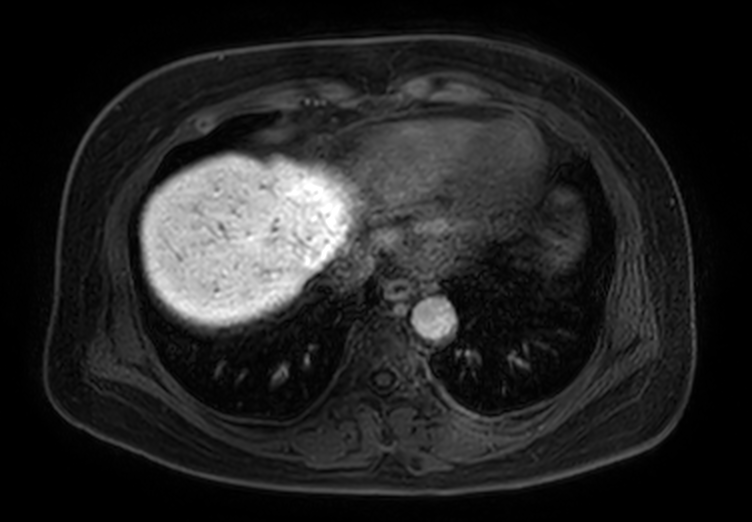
Hepatobiliary-phase MRI of the liver with Gd-EOB-DTPA, axial slice.
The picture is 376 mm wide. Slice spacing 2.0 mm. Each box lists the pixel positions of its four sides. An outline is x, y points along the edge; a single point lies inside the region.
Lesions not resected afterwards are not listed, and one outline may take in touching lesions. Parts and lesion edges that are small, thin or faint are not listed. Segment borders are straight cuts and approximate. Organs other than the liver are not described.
{"Couinaud segment IV": "outline (230, 154) (258, 162) (285, 158) (331, 176) (341, 186) (347, 214) (343, 237) (335, 249) (324, 255) (310, 245) (232, 167) (224, 157)", "Couinaud segment VII": "left=150, top=278, right=303, bottom=323", "Couinaud segment VIII": "outline (220, 156) (284, 222) (325, 256) (305, 279) (148, 275) (142, 220) (150, 198) (174, 176)"}
No lesion that was later resected is cut by this slice.